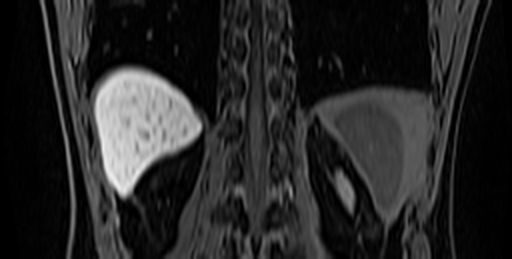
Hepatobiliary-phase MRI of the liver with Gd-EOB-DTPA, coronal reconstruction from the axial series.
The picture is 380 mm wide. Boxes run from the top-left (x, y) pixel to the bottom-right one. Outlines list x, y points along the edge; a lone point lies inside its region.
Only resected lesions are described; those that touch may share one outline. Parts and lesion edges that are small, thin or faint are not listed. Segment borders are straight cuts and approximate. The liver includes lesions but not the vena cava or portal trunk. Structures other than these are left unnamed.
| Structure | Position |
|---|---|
| liver | outline 118,65 141,65 137,69 139,73 166,77 169,83 191,102 191,108 194,113 199,114 201,122 201,136 196,141 184,145 182,149 174,149 172,153 162,153 160,157 155,157 133,183 133,189 125,201 106,180 100,152 102,138 98,136 94,116 94,94 104,78 |
| spleen | outline 359,101 370,101 396,117 401,130 397,136 405,142 399,171 403,184 397,187 395,209 389,213 374,205 366,171 354,160 352,150 342,144 340,130 334,128 340,110 357,109 |
No lesion that was later resected is cut by this slice.